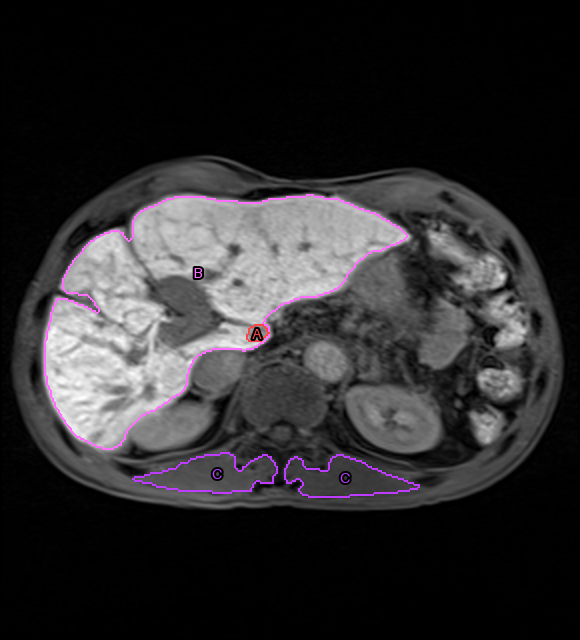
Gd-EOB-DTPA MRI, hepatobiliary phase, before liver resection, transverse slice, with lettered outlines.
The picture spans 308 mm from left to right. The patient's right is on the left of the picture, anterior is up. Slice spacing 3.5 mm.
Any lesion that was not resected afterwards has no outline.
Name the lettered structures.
A: liver lesion (later resected)
B: liver
C: paraspinal musculature